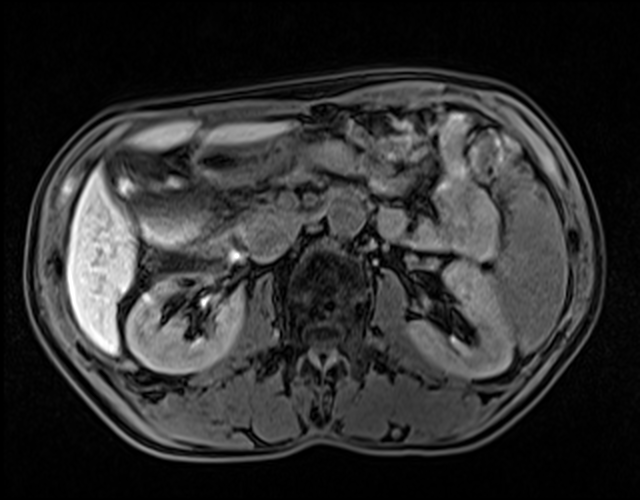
Gd-EOB-DTPA MRI, hepatobiliary phase, before liver resection, transverse slice.
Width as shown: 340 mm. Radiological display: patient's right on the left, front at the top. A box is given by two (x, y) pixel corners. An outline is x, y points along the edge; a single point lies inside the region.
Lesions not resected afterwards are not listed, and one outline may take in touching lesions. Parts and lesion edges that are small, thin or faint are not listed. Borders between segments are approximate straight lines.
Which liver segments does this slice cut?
Couinaud segments III, IV, V and VI.
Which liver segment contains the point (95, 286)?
Couinaud segment VI.